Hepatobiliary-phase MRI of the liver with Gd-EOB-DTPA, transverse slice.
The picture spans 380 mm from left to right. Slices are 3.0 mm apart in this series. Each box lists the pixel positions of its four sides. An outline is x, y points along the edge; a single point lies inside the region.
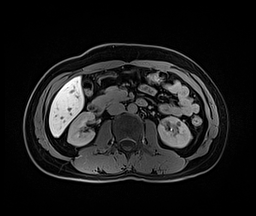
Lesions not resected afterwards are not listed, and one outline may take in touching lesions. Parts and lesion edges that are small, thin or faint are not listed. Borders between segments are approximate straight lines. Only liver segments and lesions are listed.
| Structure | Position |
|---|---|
| segment V | left=51, top=77, right=83, bottom=110 |
| segment VI | left=49, top=110, right=80, bottom=136 |
This slice passes through no resected lesion.